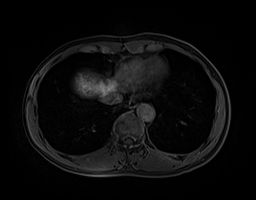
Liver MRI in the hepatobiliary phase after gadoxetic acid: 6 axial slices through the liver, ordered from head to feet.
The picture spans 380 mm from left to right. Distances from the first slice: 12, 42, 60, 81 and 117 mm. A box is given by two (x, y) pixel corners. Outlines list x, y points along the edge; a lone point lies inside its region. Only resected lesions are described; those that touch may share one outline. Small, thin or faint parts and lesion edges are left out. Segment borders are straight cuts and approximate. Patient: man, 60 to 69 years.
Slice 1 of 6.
Seen here: Couinaud segments IV and VIII.
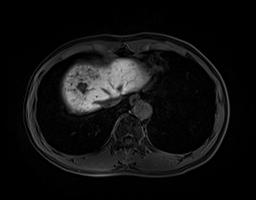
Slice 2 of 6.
Seen here: Couinaud segments II, IV, VII and VIII. Liver lesion at (76, 82)-(86, 94), lying in Couinaud segment VIII, longest diameter 20 mm here, hypointense relative to the liver.
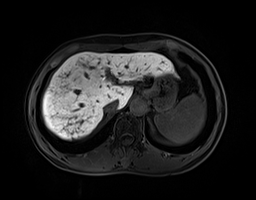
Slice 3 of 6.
Seen here: Couinaud segments I, II, IV, VII and VIII.
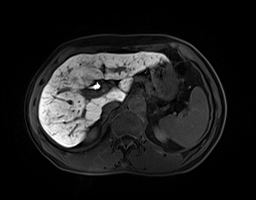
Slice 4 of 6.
Seen here: Couinaud segments I, III, IV, V and VI.
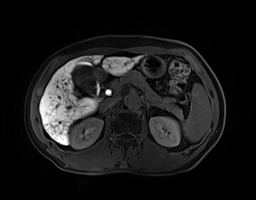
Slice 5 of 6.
Seen here: Couinaud segments III, V and VI.
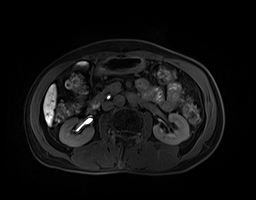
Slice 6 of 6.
Seen here: the liver.
Summary: liver lesion in Couinaud segment VIII, up to 20 mm across; later resected. Pathology after resection: hepatic metastasis.